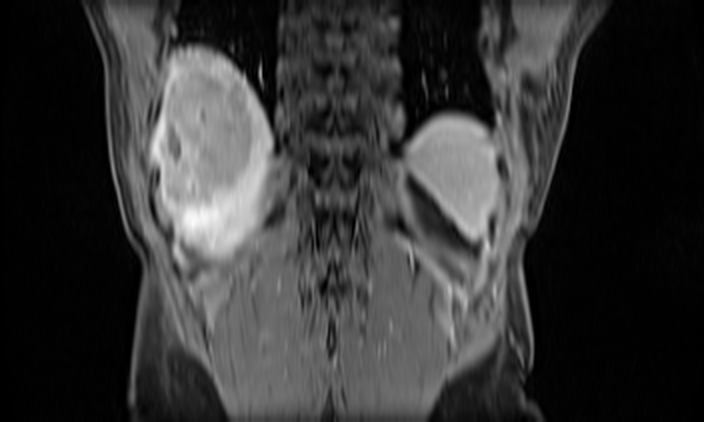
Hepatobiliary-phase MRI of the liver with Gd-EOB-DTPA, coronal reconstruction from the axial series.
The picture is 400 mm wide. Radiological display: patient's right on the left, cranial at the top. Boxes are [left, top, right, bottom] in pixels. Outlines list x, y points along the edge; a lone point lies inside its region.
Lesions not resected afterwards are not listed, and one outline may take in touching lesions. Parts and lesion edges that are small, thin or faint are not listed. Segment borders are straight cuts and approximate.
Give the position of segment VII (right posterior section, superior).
Outline 177,47 218,47 249,80 261,106 273,146 261,201 267,214 256,231 175,231 180,212 165,210 152,199 160,193 160,170 149,168 146,159 152,156 150,138.
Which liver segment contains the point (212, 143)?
Segment VII (right posterior section, superior).
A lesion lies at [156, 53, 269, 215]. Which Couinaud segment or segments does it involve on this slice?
Segment VII.
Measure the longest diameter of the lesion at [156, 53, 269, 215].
About 95 mm.
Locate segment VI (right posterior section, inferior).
Outline 182,232 249,232 249,235 241,238 243,251 237,252 235,257 200,257 202,249 192,242 185,242.
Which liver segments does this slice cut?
Segments VI and VII.